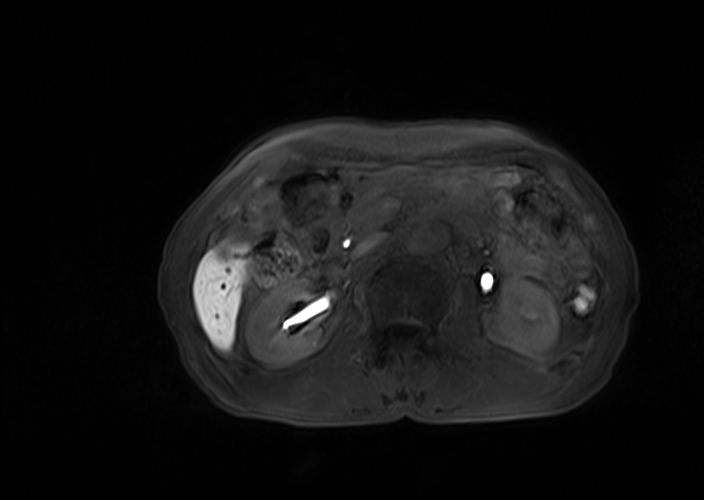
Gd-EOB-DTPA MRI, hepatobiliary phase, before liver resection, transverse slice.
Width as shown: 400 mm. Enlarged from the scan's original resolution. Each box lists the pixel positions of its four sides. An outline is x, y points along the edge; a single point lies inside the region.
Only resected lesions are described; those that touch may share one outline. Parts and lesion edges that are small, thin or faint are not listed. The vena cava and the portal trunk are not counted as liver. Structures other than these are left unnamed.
Located structures:
- Liver: left=196, top=224, right=255, bottom=349
- Right paraspinal muscle group: (331, 387)
- Left paraspinal muscle group: (458, 385)
- Focal liver lesion: left=220, top=246, right=233, bottom=259 and left=230, top=224, right=255, bottom=243; 16 mm across on this slice (largest piece); hypointense to the surrounding liver